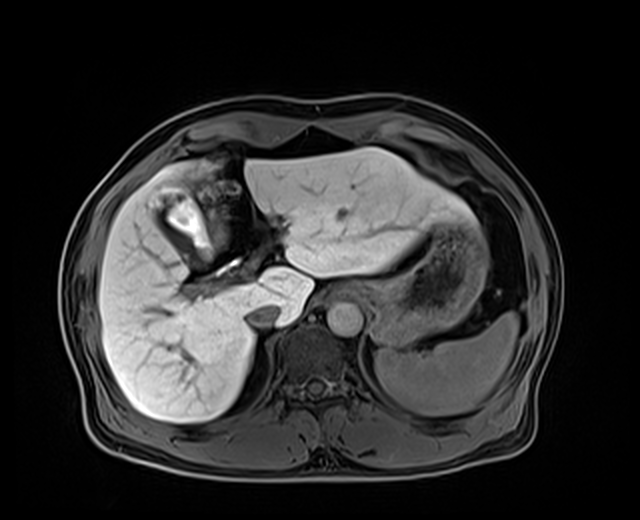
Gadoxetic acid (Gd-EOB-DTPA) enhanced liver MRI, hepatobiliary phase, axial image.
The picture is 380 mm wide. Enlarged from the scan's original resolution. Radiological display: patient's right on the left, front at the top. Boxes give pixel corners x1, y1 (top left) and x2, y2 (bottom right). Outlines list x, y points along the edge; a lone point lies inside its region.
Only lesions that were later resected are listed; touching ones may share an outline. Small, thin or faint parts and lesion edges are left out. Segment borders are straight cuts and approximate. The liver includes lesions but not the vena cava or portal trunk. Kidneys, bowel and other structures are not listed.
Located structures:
- Liver: box x1=98 y1=148 x2=481 y2=421
- Spleen: outline 506,314 511,314 515,320 511,355 497,381 473,403 455,409 420,409 404,403 382,385 374,367 378,352 389,350 409,354 410,358 429,358 440,346 481,338 496,320
No resected lesion lies on this slice.